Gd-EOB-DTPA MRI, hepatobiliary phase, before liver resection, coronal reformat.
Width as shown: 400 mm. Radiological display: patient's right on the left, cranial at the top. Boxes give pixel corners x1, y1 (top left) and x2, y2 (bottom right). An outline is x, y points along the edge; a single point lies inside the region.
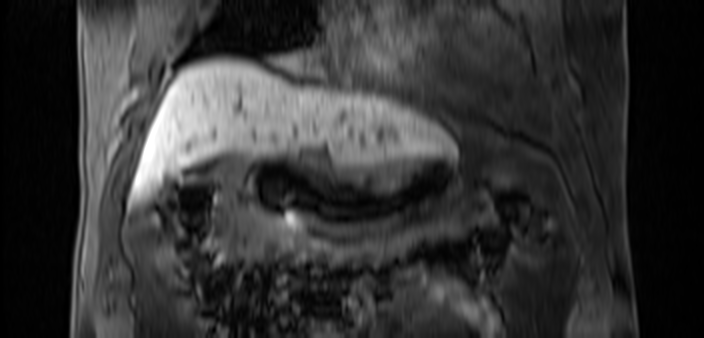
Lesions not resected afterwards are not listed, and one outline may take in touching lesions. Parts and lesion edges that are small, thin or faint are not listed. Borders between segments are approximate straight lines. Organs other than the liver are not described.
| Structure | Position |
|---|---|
| segment II | x1=308 y1=95 x2=441 y2=131 |
| segment III | x1=318 y1=132 x2=459 y2=168 |
| segment IV | x1=142 y1=58 x2=327 y2=174 |
| segment V | x1=128 y1=153 x2=163 y2=205 |
No lesion that was later resected is cut by this slice.